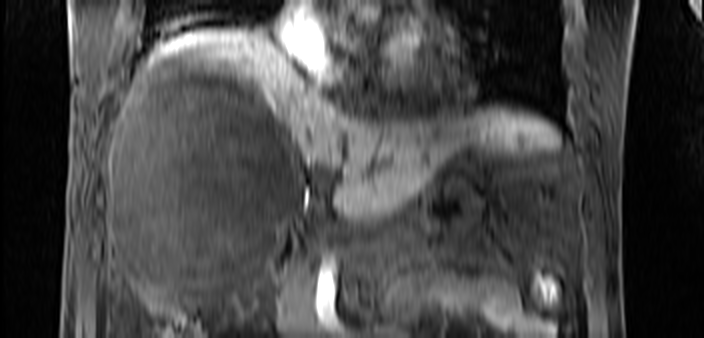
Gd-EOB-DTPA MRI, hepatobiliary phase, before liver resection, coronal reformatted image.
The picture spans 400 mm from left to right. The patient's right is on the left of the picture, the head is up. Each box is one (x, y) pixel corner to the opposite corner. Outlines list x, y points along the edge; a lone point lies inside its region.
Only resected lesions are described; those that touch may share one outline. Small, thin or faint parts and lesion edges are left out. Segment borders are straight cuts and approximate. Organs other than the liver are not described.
Couinaud segment II occupies outline 487,111 522,111 538,121 550,121 561,138 557,151 459,147 428,179 344,179 344,170 336,167 342,146 339,116 366,121 369,127 398,127 401,121 469,121. Couinaud segment III: outline 344,180 425,180 425,183 388,216 374,216 372,221 351,221 349,216 341,216 334,204 338,186. Couinaud segment IV: outline 310,90 321,91 317,98 327,101 339,122 341,146 335,163 310,162. Couinaud segment V: outline 111,179 299,180 291,220 285,223 289,230 281,239 283,252 261,270 273,294 193,300 194,311 147,311 120,273 124,265 106,215. Couinaud segment VIII is seen at outline 189,26 240,26 243,32 260,32 289,59 309,90 309,162 303,165 300,179 112,178 108,162 112,138 132,75 144,67 144,59 157,42 186,32. The focal liver lesion is seen at outline 180,48 203,48 209,63 248,63 266,74 265,98 305,162 289,230 279,233 283,252 265,260 258,279 155,311 118,252 112,165 146,75 163,53, located in Couinaud segments V and VIII, measuring 152 mm on this slice, hypointense to the surrounding liver.